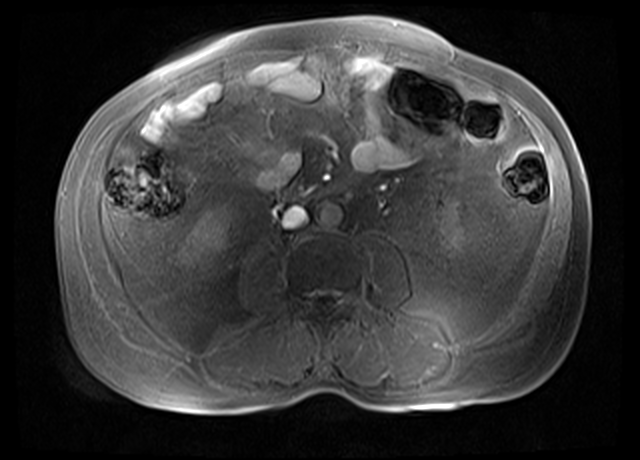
Gadoxetic acid (Gd-EOB-DTPA) enhanced liver MRI, hepatobiliary phase, axial slice.
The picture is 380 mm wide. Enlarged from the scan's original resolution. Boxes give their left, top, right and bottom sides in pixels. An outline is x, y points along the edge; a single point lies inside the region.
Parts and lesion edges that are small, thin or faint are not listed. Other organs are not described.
The right paraspinal muscle group lies at outline (288, 328) (303, 328) (311, 336) (307, 365) (295, 381) (274, 383) (264, 379) (259, 393) (232, 393) (216, 389) (204, 375) (202, 360) (206, 356) (227, 350) (248, 334) (261, 336) (274, 330) (283, 334). The left paraspinal muscle group is seen at outline (362, 312) (373, 320) (376, 328) (399, 326) (412, 338) (443, 346) (443, 369) (435, 377) (405, 389) (388, 387) (387, 379) (375, 385) (362, 385) (348, 379) (338, 365) (334, 338) (340, 330) (353, 328) (354, 320).